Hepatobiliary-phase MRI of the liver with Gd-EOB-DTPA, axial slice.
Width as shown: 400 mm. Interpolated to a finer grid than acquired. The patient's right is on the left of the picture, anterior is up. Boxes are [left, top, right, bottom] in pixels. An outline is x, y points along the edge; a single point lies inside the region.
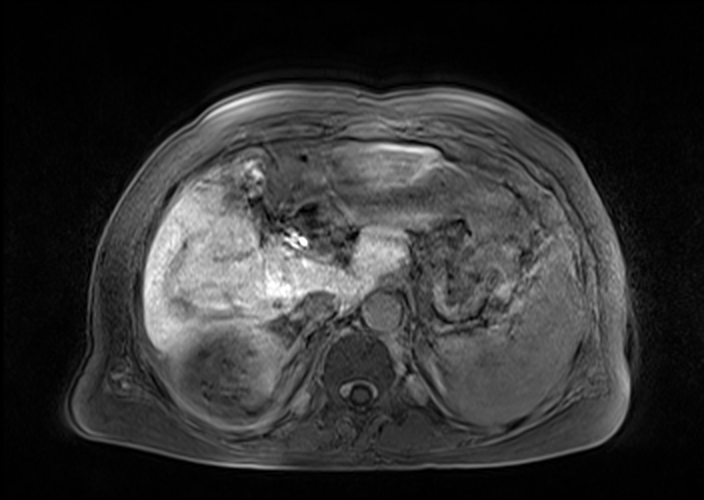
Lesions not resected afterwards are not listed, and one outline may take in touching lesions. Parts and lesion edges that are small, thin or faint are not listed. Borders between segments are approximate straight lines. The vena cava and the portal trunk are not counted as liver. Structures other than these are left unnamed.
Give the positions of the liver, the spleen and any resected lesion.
The liver occupies outline 196,182 219,184 223,201 255,222 262,242 277,242 316,264 345,270 364,226 389,226 407,236 407,257 353,305 340,303 329,289 310,287 293,300 291,311 271,320 285,359 269,399 241,421 192,409 172,387 170,354 150,341 144,327 150,248 172,206 and outline 360,140 389,140 400,144 429,146 439,152 439,157 427,171 405,183 391,187 374,187 370,180 362,175 348,153 348,146. The spleen is seen at outline 556,246 567,250 571,283 575,284 575,327 571,328 569,353 551,374 539,399 509,413 484,413 466,403 452,387 450,364 466,346 482,338 501,342 510,337 534,309 542,264. The hepatic lesion is seen at outline 216,326 243,326 255,332 275,356 277,379 273,393 253,415 241,421 226,421 192,409 174,391 170,381 170,360 174,352 194,334, located in segment VI, 62 mm across on this slice, hypointense relative to the liver.